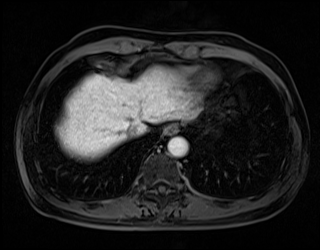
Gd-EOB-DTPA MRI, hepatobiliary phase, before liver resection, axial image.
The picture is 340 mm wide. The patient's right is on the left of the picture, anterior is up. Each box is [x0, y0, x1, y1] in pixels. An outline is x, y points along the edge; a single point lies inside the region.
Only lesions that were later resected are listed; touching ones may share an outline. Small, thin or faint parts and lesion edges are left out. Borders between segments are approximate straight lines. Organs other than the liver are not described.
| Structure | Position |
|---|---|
| S1 | [134, 121, 147, 134] |
| S2 | [138, 66, 198, 122] |
| S4 | outline 95,74 109,79 120,78 128,82 138,81 140,120 130,123 123,117 77,88 86,77 |
| S7 | outline 121,133 124,136 122,140 115,144 107,151 94,157 82,157 73,155 68,152 62,144 62,141 83,140 |
| S8 | outline 76,89 129,122 123,132 83,139 61,140 56,130 57,126 64,116 67,99 |
No resected lesion lies on this slice.